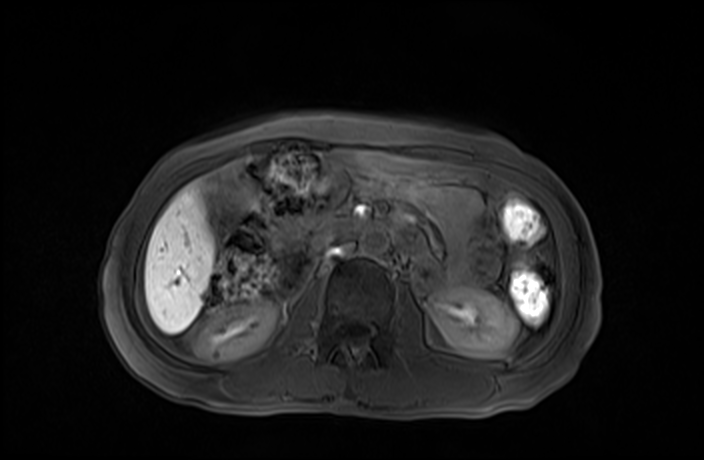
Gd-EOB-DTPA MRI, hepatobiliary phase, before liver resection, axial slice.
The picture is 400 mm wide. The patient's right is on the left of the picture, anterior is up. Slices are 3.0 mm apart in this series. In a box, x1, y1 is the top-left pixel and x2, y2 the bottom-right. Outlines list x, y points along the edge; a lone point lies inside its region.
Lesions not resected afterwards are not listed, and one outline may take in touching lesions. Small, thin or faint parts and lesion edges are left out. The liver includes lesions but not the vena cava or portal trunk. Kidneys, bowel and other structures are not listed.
The liver lies at outline 186,188 195,192 203,208 213,248 213,263 199,315 183,331 172,335 164,333 150,315 146,303 146,258 160,214 168,202. The right back muscle group (paraspinal) lies at (299, 374). The left back muscle group (paraspinal) lies at (413, 376).
No lesion that was later resected is cut by this slice.